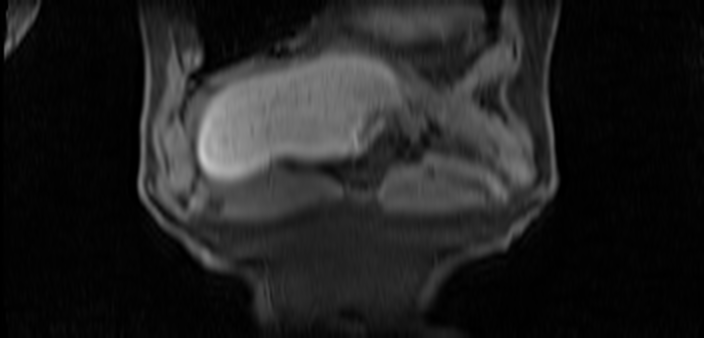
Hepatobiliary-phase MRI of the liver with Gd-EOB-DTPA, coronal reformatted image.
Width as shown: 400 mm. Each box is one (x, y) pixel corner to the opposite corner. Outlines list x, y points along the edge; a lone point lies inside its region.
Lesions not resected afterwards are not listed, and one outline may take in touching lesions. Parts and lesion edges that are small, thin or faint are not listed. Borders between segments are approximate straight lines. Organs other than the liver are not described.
S2 lies at (340, 74). S3 is seen at (308, 128). S4 lies at (239, 138).